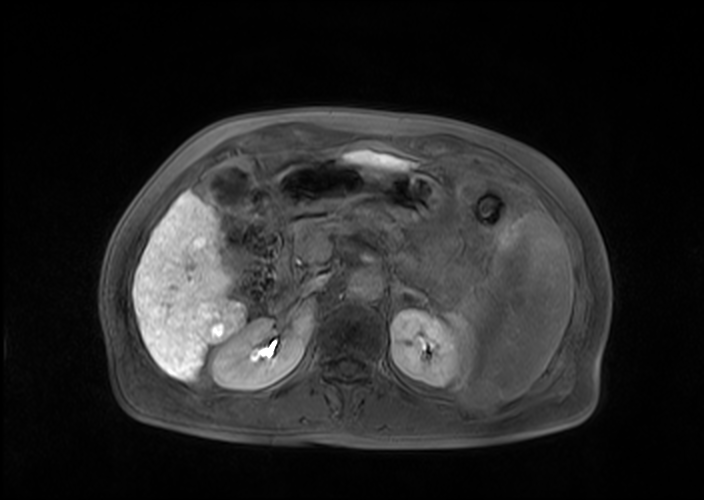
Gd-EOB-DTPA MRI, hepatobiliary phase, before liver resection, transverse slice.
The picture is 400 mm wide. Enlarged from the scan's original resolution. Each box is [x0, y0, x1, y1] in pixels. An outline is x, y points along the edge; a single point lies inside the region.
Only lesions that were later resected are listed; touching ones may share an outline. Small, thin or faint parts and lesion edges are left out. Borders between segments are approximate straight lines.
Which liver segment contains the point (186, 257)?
Segment V (right anterior section, inferior).
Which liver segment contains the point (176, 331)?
Segment VI (right posterior section, inferior).
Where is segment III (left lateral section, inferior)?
[344, 150, 415, 173].
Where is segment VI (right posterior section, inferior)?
[136, 292, 245, 379].
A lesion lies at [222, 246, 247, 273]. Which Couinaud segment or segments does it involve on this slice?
Segment V.
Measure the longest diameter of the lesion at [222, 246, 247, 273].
About 18 mm.
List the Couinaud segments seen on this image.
Segments III, V and VI.